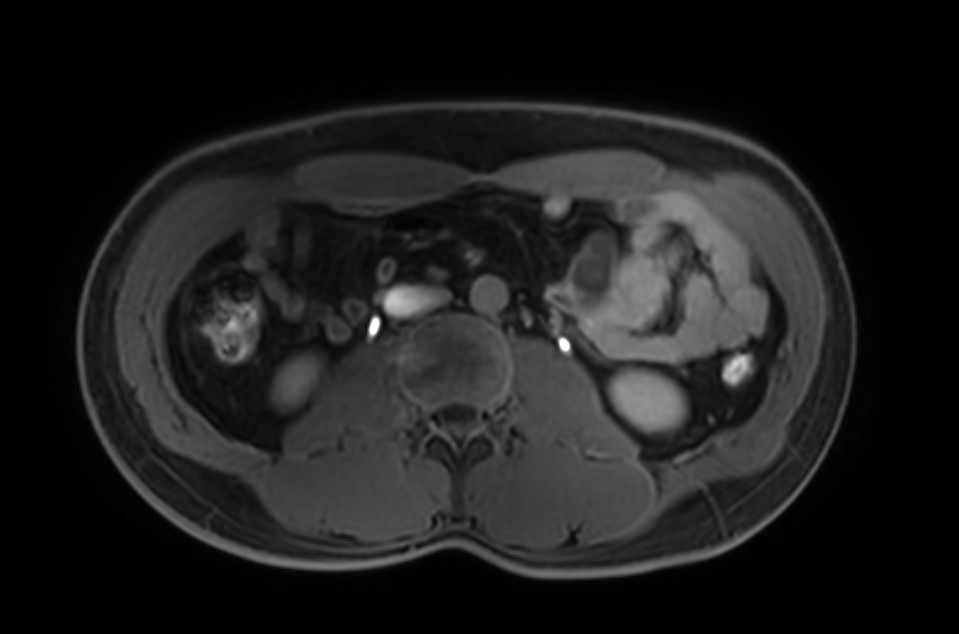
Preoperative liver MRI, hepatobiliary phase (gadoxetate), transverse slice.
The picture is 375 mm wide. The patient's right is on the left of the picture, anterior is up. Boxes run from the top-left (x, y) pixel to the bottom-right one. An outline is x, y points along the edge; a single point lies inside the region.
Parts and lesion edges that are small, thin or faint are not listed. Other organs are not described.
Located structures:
- Right paraspinal musculature: outline 375,447 406,452 407,461 424,456 447,470 449,494 426,531 359,540 330,529 301,533 274,517 265,494 269,470 288,461 346,456
- Left paraspinal musculature: outline 551,440 580,459 627,459 646,470 652,506 641,522 609,540 587,540 573,529 563,545 547,549 493,538 487,525 477,522 471,468 484,459 513,461 525,447